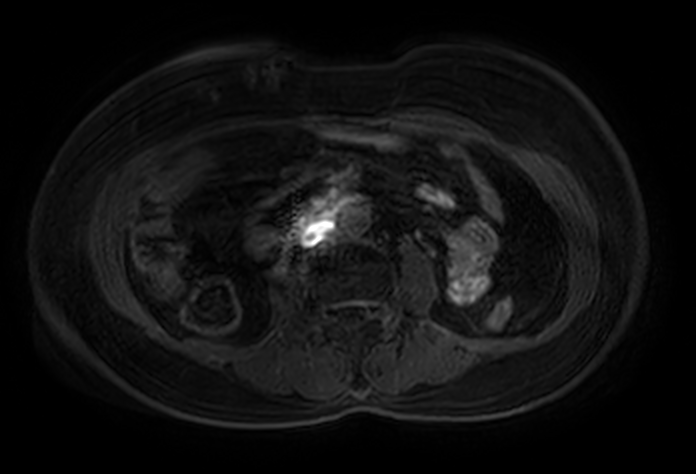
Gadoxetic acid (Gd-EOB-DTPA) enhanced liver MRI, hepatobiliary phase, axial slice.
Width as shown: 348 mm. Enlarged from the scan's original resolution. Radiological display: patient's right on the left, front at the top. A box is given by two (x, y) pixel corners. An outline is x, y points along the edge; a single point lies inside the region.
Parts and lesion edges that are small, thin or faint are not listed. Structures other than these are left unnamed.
{"right paraspinal muscle group": "(236, 332)-(345, 399)", "left paraspinal muscle group": "(366, 324)-(475, 391)"}